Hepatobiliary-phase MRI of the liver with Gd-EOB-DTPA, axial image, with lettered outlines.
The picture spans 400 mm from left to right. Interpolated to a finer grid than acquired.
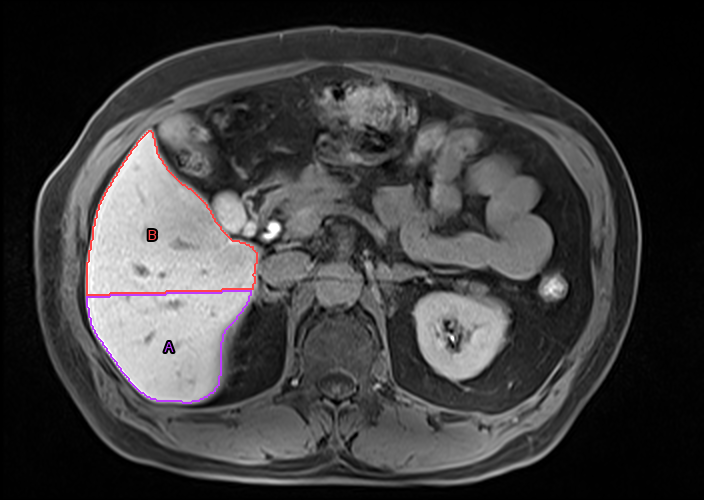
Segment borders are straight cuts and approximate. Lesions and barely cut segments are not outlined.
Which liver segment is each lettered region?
A: segment VI
B: segment V